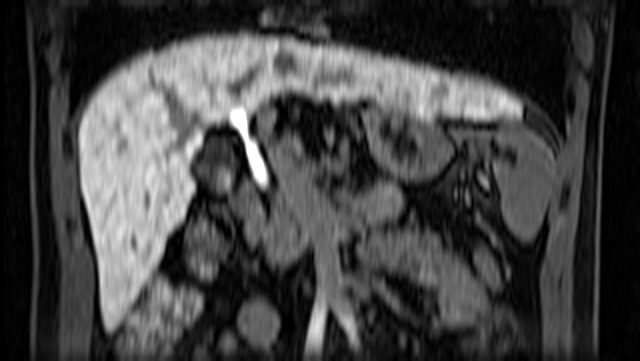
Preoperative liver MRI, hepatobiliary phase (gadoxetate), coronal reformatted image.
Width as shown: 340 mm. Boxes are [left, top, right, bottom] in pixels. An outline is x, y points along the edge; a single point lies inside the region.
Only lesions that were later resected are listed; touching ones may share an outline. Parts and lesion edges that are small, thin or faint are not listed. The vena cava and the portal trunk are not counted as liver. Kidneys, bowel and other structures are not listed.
Liver: outline 191,34 274,34 305,45 376,51 413,68 488,79 515,97 519,111 499,117 409,112 379,101 319,101 287,89 229,117 209,117 189,165 193,190 183,218 167,232 157,263 121,320 105,326 98,255 80,179 80,125 90,97 117,68. The spleen lies at [494, 130, 553, 242].
This slice passes through no resected lesion.